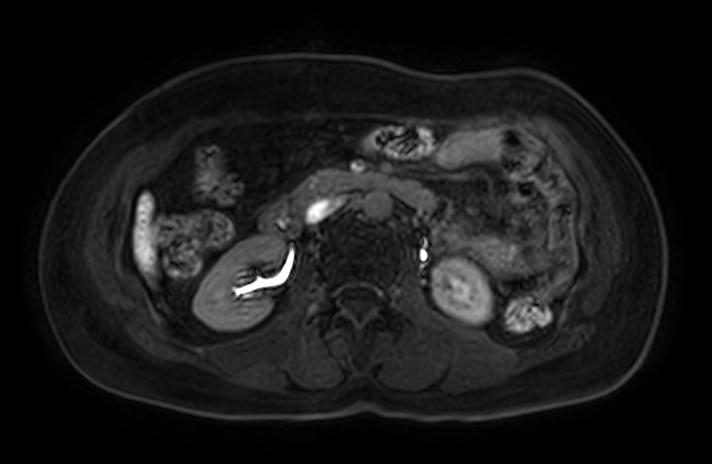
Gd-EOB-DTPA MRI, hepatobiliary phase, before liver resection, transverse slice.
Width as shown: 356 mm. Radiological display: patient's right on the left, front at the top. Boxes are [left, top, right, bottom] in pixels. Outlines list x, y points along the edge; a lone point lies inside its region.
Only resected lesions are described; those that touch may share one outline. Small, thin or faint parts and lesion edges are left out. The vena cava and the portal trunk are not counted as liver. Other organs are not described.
The liver lies at outline 142,196 149,196 151,200 151,211 149,212 149,219 147,220 149,245 151,246 151,265 149,267 144,267 140,263 138,254 136,253 138,204. Right paraspinal muscle group (erector spinae): outline 300,328 317,328 320,338 341,332 341,343 355,354 341,385 310,389 282,369 291,387 274,391 238,379 212,361 218,348 231,348 276,332 289,336. The left paraspinal muscle group (erector spinae) is seen at outline 414,326 458,342 513,350 521,363 515,373 478,387 473,393 446,393 442,389 451,369 446,369 425,389 390,389 380,379 378,344 388,332 397,334 401,340.
This slice passes through no resected lesion.